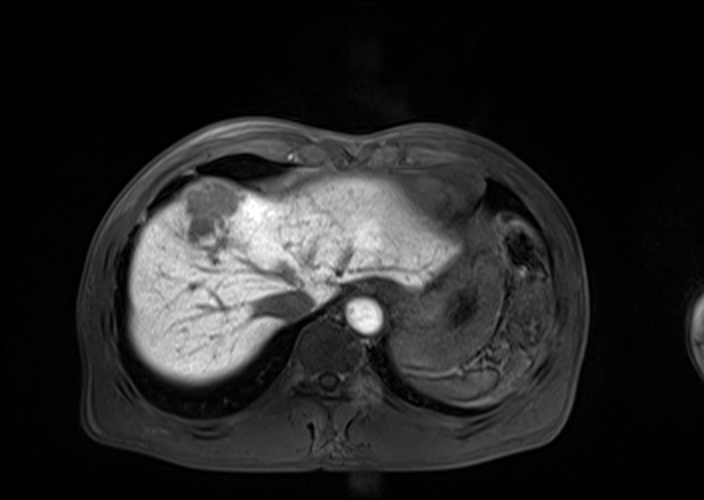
Gadoxetic acid (Gd-EOB-DTPA) enhanced liver MRI, hepatobiliary phase, transverse slice.
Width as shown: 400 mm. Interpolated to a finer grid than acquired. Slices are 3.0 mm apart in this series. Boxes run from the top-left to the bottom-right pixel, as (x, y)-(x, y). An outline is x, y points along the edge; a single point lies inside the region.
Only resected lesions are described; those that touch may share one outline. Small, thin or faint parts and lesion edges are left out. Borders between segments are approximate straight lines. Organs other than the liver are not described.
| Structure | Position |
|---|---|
| segment 1 | outline (308, 282) (329, 282) (335, 286) (335, 293) (323, 305) (314, 307) (314, 300) (304, 289) (304, 284) |
| segment 2 | outline (334, 178) (365, 178) (391, 184) (422, 218) (453, 242) (457, 248) (455, 253) (421, 285) (406, 285) (383, 275) (362, 275) (347, 281) (314, 281) (308, 188) |
| segment 4 | outline (208, 180) (266, 200) (283, 200) (307, 190) (313, 281) (298, 285) (288, 279) (190, 191) |
| segment 7 | outline (258, 304) (267, 304) (267, 313) (277, 320) (277, 327) (243, 363) (205, 381) (186, 381) (158, 371) (142, 357) (132, 337) (130, 322) (134, 310) (231, 308) |
| segment 8 | outline (188, 190) (291, 280) (291, 287) (268, 295) (267, 303) (257, 305) (134, 309) (130, 297) (130, 272) (142, 232) (160, 210) (181, 200) |
| hepatic lesion | outline (206, 184) (223, 184) (241, 194) (243, 201) (235, 213) (223, 216) (221, 229) (204, 235) (199, 243) (188, 243) (186, 234) (192, 216) (184, 209) (186, 196) (190, 190); lying in segments 4 and 8; 41 mm across on this slice; hypointense to the surrounding liver |